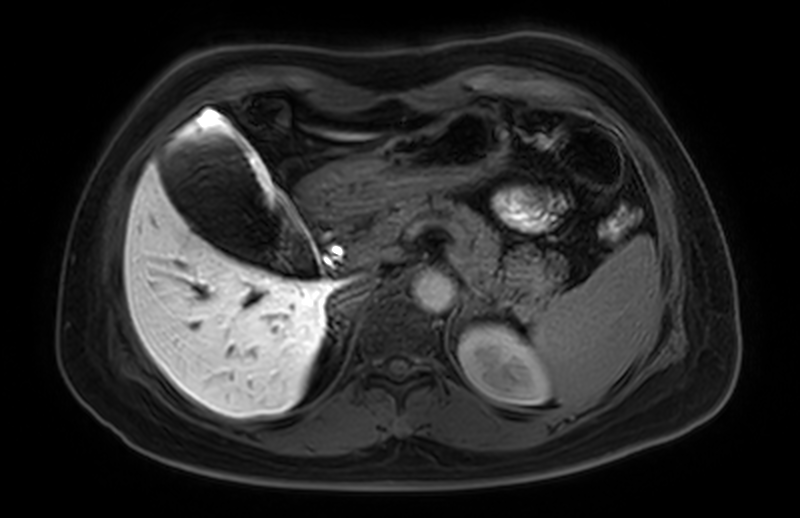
Hepatobiliary-phase MRI of the liver with Gd-EOB-DTPA, axial image.
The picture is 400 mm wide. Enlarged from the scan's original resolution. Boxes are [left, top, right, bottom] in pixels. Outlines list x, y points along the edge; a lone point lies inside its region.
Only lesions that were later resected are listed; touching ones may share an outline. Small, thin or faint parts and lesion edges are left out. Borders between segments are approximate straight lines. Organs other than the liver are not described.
Segment V lies at outline 148,166 155,166 169,203 189,231 216,252 246,268 282,280 327,282 331,286 329,293 307,299 204,295 181,301 128,301 124,281 126,228 134,192. Segment VI: [128, 296, 325, 417].
This slice passes through no resected lesion.